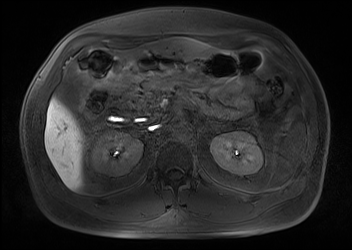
Gd-EOB-DTPA MRI, hepatobiliary phase, before liver resection, axial image.
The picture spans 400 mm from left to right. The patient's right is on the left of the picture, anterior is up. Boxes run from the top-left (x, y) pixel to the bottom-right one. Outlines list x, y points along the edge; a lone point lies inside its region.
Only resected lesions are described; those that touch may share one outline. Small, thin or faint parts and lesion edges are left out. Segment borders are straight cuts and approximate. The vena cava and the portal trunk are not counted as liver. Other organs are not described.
The liver occupies outline 55,96 63,101 70,109 80,132 81,183 77,188 71,188 65,184 46,149 44,133 47,112 50,101. The spleen lies at outline 296,121 303,124 303,147 301,148 295,164 291,167 291,169 283,178 279,180 278,178 276,178 276,159 280,154 279,148 286,134. Right paraspinal muscle group (erector spinae): outline 144,185 152,186 154,192 159,195 163,191 171,192 171,203 165,205 162,213 142,218 115,218 99,211 99,207 101,205 109,205 113,200 118,199 124,194. The left paraspinal muscle group (erector spinae) lies at outline 200,185 214,189 220,194 229,194 250,203 252,208 249,214 239,219 213,219 187,210 187,205 182,203 179,198 181,191 188,190 191,194 195,195.
This slice passes through no resected lesion.